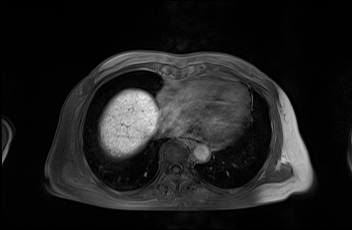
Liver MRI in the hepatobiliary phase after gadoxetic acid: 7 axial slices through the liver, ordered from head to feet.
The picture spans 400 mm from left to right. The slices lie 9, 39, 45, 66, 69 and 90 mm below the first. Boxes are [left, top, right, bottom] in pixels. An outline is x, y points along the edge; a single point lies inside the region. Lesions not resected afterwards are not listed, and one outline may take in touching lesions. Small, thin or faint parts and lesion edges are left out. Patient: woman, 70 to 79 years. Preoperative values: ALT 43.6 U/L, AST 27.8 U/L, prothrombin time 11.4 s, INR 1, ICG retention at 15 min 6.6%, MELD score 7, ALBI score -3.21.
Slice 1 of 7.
Shows the liver.
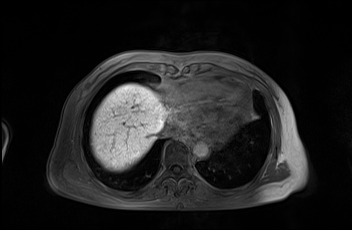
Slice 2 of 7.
Shows the liver.
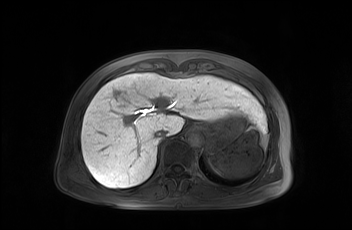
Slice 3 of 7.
Shows the liver.
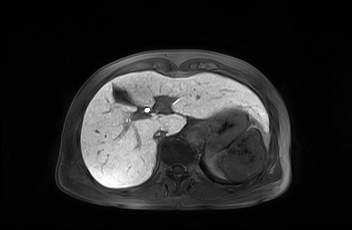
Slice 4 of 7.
Shows the liver.
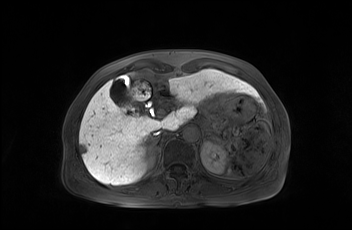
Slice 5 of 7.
Shows the liver. Liver lesion at [79, 143, 87, 153], 13 mm across on this slice, hypointense relative to the liver.
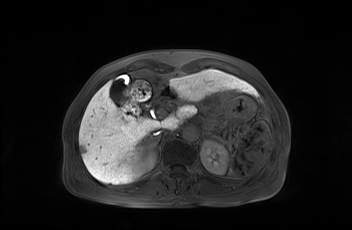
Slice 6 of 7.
Shows the liver. Liver lesion at [79, 144, 86, 153], 11 mm across on this slice, darker than the surrounding parenchyma.
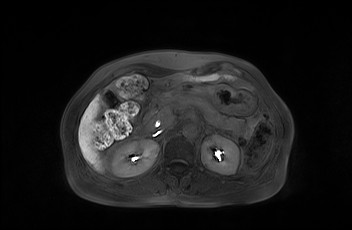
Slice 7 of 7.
Shows the liver.
Summary: liver lesion, up to 13 mm across; later resected. Pathology after resection: hepatocellular carcinoma. Pathology of the surrounding liver: fibrosis or cirrhosis.
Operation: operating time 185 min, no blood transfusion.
Outcome: no grade B/C post-hepatectomy liver failure.